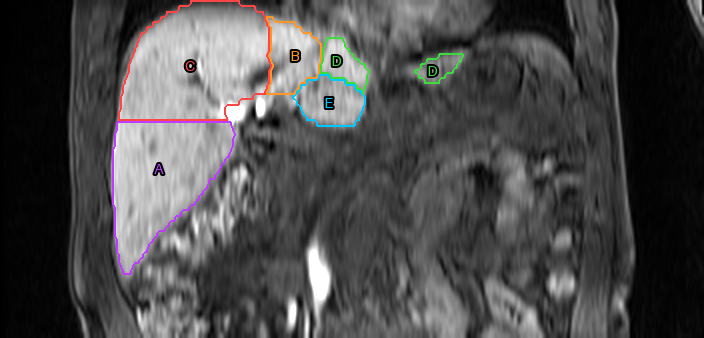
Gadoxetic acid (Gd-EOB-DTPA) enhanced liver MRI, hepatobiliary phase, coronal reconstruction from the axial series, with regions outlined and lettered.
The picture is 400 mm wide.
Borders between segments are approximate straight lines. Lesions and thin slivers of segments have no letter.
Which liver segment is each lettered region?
A: segment V
B: segment IV
C: segment VIII
D: segment II
E: segment I